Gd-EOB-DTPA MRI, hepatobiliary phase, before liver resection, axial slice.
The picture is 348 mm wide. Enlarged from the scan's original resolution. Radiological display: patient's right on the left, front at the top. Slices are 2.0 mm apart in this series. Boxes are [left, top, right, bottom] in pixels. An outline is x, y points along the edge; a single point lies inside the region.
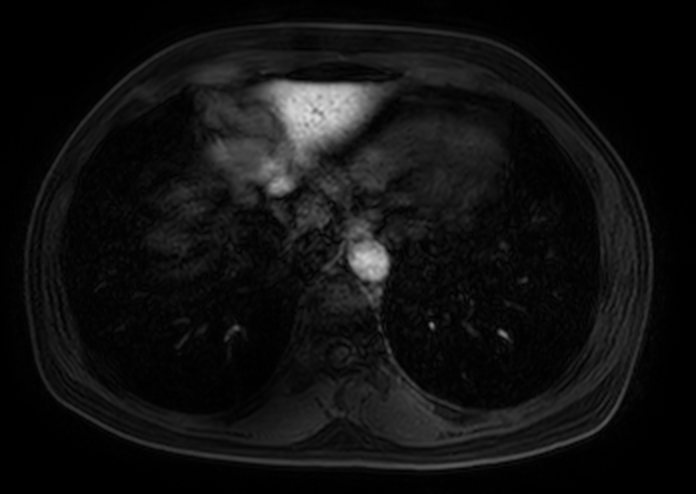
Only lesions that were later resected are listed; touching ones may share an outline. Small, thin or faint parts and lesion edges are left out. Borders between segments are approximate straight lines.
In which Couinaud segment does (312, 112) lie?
Segment II (left lateral section, superior).
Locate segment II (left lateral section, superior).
Outline 274,78 294,82 361,80 395,89 381,100 365,123 316,145 294,143 282,120 252,91 275,84 and outline 262,140 273,142 275,149 281,154 287,169 293,176 293,187 285,193 278,193 274,189 274,182 268,173 268,162 260,151.
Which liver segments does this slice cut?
Segments II, IV and VIII.